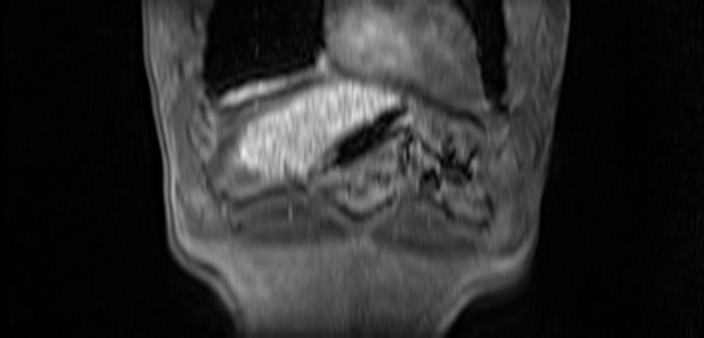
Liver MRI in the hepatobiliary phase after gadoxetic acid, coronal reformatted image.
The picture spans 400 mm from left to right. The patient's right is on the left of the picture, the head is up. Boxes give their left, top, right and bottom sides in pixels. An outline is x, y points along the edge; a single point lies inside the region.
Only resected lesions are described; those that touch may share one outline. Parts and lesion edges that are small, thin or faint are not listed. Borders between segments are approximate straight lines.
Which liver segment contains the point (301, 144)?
Couinaud segment III.
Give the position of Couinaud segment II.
left=292, top=85, right=399, bottom=121.
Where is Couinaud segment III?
left=280, top=121, right=357, bottom=173.
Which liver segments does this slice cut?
Couinaud segments II, III and IV.